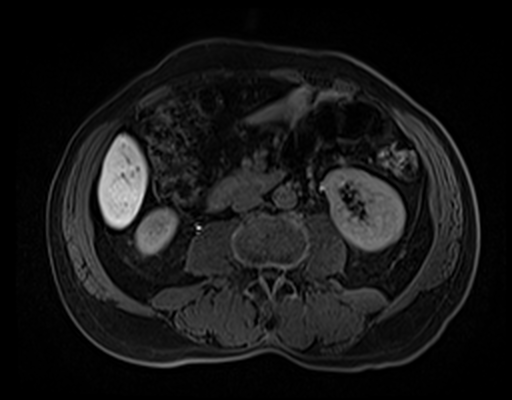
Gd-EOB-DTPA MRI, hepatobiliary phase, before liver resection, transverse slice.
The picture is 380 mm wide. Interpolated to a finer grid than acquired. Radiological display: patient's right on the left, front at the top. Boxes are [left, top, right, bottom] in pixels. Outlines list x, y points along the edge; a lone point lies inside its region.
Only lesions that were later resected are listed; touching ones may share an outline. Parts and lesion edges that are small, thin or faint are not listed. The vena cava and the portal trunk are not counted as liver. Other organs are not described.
The liver is seen at [100, 136, 145, 227]. Right paraspinal muscle group: [176, 290, 259, 345]. The left paraspinal muscle group is seen at [278, 292, 365, 349].
No resected lesion lies on this slice.